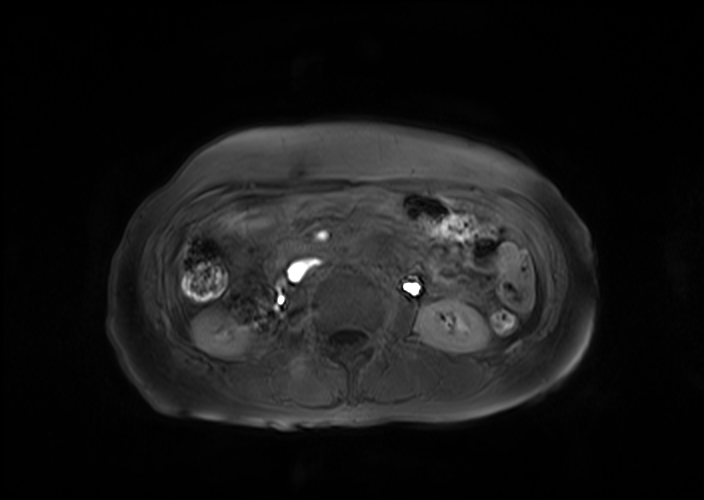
Gadoxetic acid (Gd-EOB-DTPA) enhanced liver MRI, hepatobiliary phase, axial image.
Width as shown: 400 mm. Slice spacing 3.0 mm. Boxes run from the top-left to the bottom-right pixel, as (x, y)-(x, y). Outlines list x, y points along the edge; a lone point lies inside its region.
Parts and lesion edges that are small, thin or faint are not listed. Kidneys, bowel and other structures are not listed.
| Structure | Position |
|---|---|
| right paraspinal musculature | (308, 385) |
| left paraspinal musculature | (412, 376) |